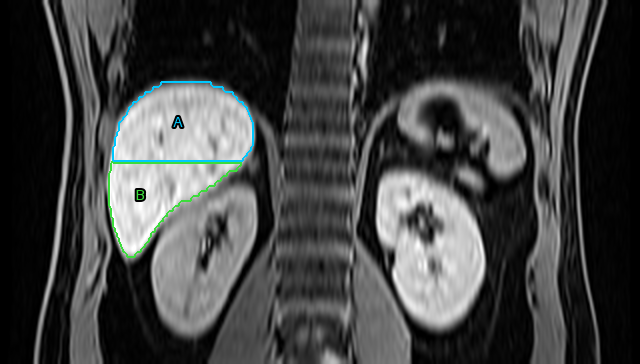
Gd-EOB-DTPA MRI, hepatobiliary phase, before liver resection, coronal reformatted image, with lettered outlines.
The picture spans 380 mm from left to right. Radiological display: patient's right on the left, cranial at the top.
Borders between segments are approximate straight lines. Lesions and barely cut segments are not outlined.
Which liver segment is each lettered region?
A: segment 7
B: segment 6